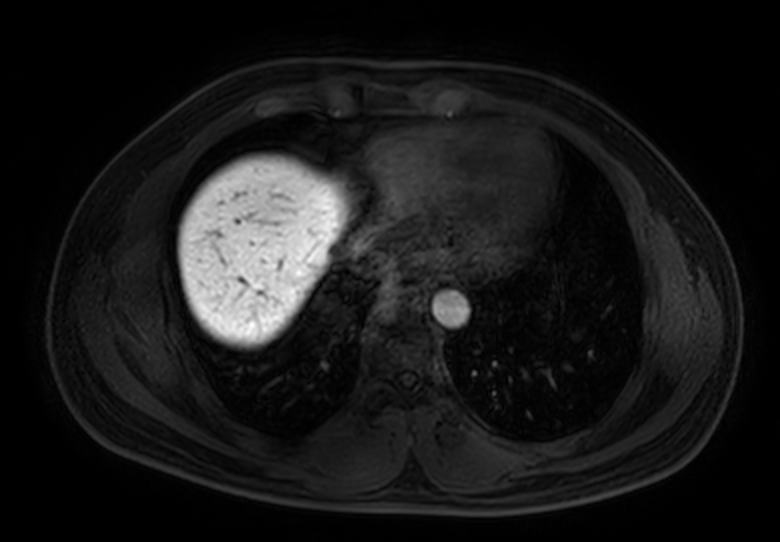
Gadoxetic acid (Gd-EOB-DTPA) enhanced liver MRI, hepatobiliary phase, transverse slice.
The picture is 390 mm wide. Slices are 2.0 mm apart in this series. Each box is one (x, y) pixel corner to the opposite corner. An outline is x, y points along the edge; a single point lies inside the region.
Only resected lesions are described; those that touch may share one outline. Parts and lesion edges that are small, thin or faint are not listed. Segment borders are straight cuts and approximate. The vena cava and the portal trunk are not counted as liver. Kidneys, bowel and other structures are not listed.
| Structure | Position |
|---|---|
| liver | (178, 160) to (345, 347) |
No resected lesion lies on this slice.